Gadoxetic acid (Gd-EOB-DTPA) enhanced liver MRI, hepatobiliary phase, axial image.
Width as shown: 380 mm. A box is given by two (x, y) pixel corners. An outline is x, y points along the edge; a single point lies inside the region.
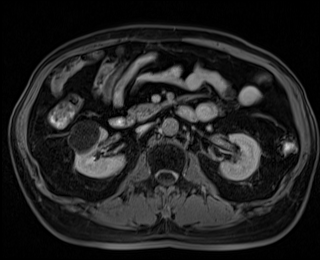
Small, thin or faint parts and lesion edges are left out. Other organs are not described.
The right paraspinal muscle group occupies (98, 194)-(160, 224). The left paraspinal muscle group lies at (171, 193)-(237, 227).